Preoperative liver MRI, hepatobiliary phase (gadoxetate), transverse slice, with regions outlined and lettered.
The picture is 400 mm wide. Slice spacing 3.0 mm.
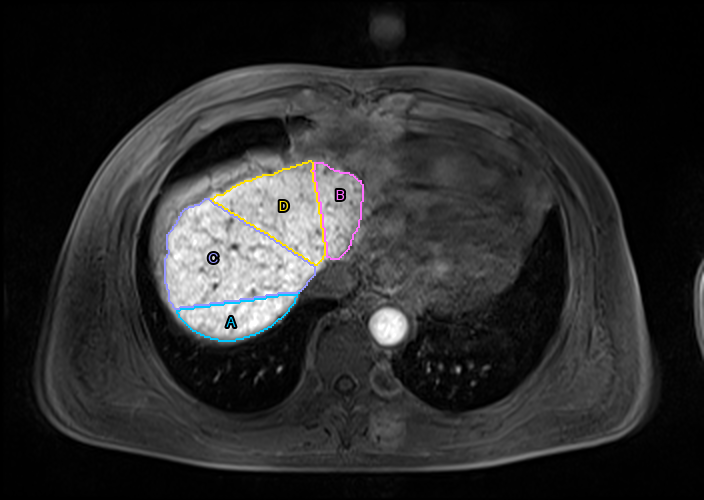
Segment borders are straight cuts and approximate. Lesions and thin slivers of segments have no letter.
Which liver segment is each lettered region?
A: segment 7
B: segment 2
C: segment 8
D: segment 4